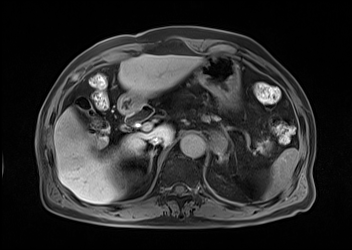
Liver MRI in the hepatobiliary phase after gadoxetic acid, axial slice.
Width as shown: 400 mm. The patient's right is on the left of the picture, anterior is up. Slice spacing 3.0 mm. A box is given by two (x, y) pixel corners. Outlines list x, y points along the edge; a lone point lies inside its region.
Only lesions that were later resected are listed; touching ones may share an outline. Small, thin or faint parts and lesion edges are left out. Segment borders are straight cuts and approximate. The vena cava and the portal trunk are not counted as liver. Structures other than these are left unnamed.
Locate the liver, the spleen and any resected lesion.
The liver lies at outline (67, 108) (71, 109) (79, 121) (89, 152) (99, 160) (107, 160) (127, 136) (135, 133) (148, 136) (155, 128) (165, 125) (172, 129) (173, 136) (169, 144) (165, 144) (156, 136) (144, 138) (143, 148) (136, 154) (121, 158) (115, 165) (114, 180) (123, 191) (121, 198) (110, 204) (90, 203) (75, 195) (57, 175) (54, 127) and box (118, 54)-(204, 95). The spleen lies at outline (287, 149) (291, 149) (296, 152) (298, 161) (293, 165) (291, 175) (289, 176) (288, 181) (283, 186) (271, 192) (266, 191) (266, 187) (269, 183) (270, 171) (272, 170) (272, 167) (280, 158) (282, 153).
No resected lesion lies on this slice.